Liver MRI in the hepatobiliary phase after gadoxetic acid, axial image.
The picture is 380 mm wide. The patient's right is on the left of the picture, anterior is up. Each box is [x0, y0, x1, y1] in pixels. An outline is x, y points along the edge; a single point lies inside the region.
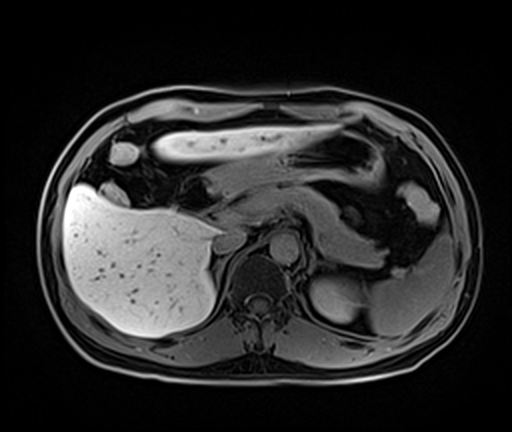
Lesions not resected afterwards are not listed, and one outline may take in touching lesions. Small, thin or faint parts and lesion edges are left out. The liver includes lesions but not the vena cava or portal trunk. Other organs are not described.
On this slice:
- Liver: [62, 186, 215, 335] and [152, 124, 345, 161]
- Spleen: outline 444,234 451,240 451,257 447,281 437,303 397,333 376,333 370,321 372,292 382,282 409,276
No resected lesion lies on this slice.